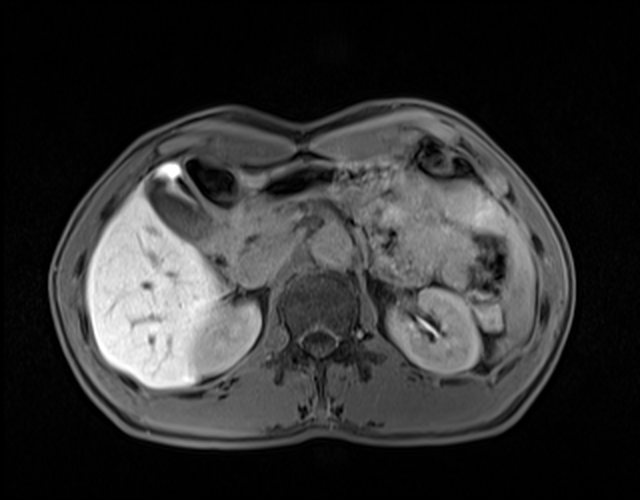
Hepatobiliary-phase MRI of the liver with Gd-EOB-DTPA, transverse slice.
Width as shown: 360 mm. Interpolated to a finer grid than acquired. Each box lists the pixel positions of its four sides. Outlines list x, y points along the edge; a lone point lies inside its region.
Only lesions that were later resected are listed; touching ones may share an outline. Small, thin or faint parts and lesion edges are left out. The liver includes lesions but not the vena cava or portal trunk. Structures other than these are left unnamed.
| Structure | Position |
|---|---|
| liver | outline (142, 182) (153, 211) (174, 234) (189, 242) (205, 258) (217, 279) (227, 288) (223, 311) (205, 330) (197, 346) (197, 383) (187, 389) (144, 389) (127, 373) (114, 369) (102, 357) (94, 341) (86, 311) (88, 258) (114, 212) |
| right paraspinal musculature | outline (266, 372) (278, 382) (288, 372) (303, 372) (311, 380) (313, 395) (299, 408) (293, 423) (268, 425) (249, 433) (210, 433) (166, 425) (148, 413) (148, 404) (158, 398) (223, 400) (244, 382) |
| left paraspinal musculature | outline (332, 366) (353, 368) (360, 384) (369, 382) (378, 366) (434, 390) (479, 384) (487, 394) (487, 403) (473, 419) (437, 427) (398, 429) (373, 421) (356, 423) (344, 417) (326, 387) |
No lesion that was later resected is cut by this slice.